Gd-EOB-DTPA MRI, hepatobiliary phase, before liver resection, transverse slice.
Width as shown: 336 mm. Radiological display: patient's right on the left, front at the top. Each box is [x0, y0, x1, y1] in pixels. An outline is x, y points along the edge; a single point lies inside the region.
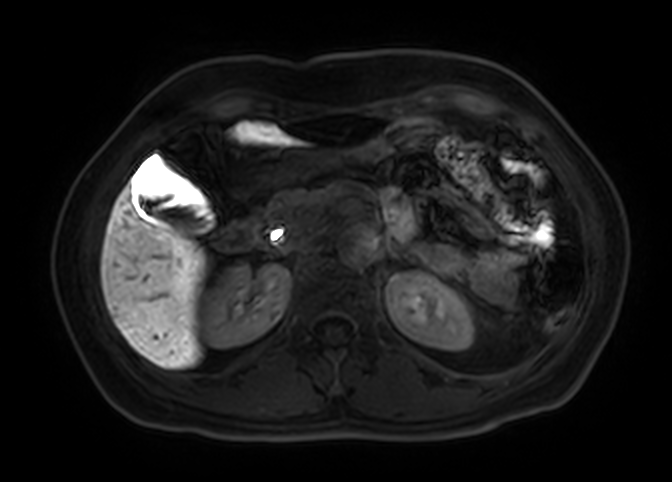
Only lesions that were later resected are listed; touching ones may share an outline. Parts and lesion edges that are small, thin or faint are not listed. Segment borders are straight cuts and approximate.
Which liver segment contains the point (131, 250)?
Segment V.
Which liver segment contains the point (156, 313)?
Segment VI.
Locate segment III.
[234, 122, 295, 145].
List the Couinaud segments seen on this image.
Segments III, V and VI.